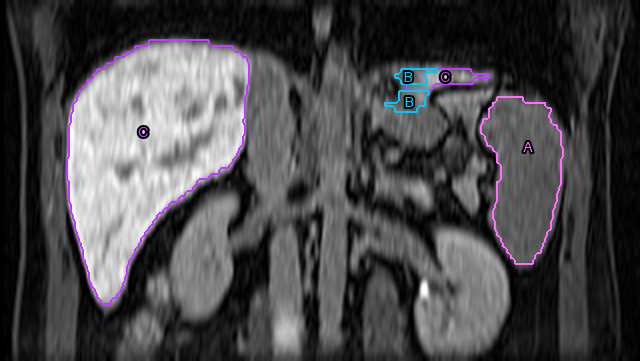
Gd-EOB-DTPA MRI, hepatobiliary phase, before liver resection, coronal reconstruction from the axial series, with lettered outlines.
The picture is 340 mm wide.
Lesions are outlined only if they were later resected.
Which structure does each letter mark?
A: spleen
B: lesion (later resected)
C: liver